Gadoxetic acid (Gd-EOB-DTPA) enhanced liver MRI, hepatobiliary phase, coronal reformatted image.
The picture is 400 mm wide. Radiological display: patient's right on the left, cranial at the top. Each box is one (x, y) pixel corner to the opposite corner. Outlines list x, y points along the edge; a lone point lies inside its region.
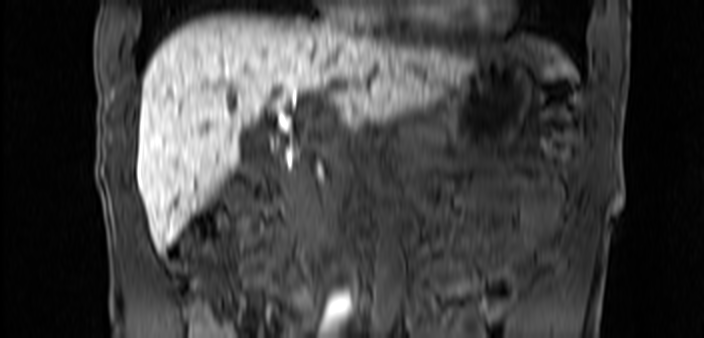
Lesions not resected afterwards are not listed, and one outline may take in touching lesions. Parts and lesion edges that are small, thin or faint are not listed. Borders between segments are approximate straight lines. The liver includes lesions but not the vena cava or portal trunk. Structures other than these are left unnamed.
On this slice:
- Liver: outline 220,11 338,26 357,37 396,42 399,48 466,53 477,67 446,99 388,126 365,120 362,131 347,131 338,120 334,126 315,126 314,115 257,115 255,130 237,138 239,162 231,178 189,217 163,258 150,236 134,172 142,75 158,43 177,26
- Hepatic lesion: (314, 100) to (339, 126); located in segments II and III; 20 mm across on this slice; hypointense to the surrounding liver